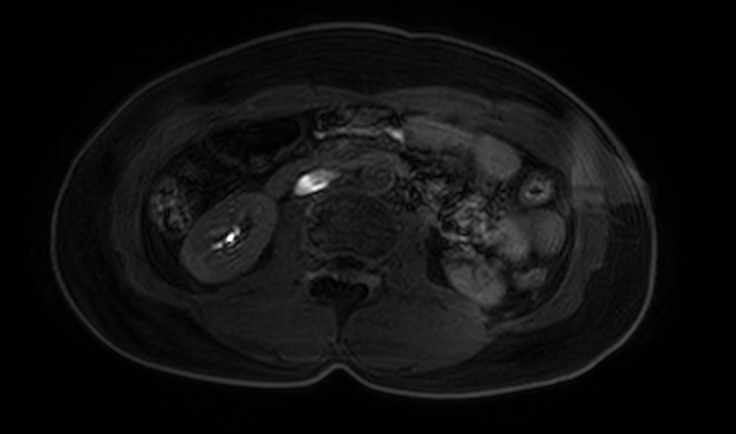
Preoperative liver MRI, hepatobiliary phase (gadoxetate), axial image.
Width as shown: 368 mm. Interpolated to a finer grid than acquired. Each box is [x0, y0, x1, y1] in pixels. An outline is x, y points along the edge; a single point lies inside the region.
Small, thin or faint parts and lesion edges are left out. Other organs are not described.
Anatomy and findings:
- Right paraspinal musculature: outline 274,284 301,286 312,302 333,310 335,337 321,359 264,363 228,345 212,329 208,321 212,304
- Left paraspinal musculature: outline 394,298 435,304 479,322 483,328 481,347 461,363 421,371 364,361 346,341 346,326 354,312